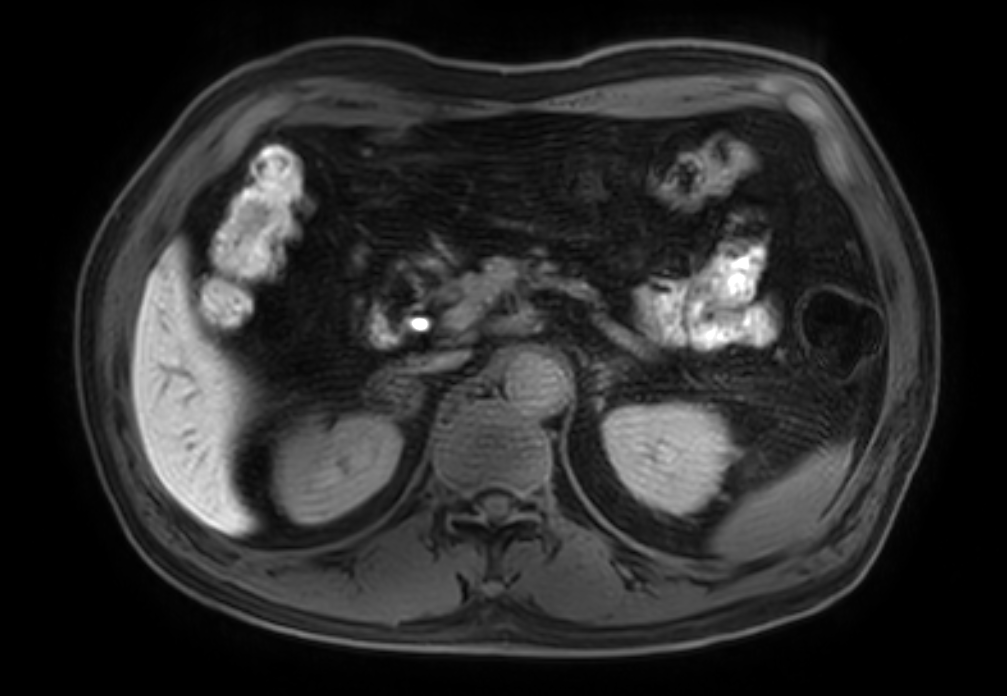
Gadoxetic acid (Gd-EOB-DTPA) enhanced liver MRI, hepatobiliary phase, axial slice.
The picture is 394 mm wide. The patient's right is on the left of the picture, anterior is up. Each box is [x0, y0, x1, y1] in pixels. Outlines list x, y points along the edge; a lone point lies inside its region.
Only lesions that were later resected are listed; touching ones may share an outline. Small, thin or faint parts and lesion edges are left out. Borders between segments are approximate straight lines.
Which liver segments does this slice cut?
Segments 5 and 6.
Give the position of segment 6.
Outline 219,457 223,482 251,522 246,533 228,535 199,523 169,498 156,479.
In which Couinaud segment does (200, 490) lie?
Segment 6.
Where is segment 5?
Outline 170,245 182,247 189,292 225,370 232,407 220,456 156,478 134,406 131,335 142,313 151,271.